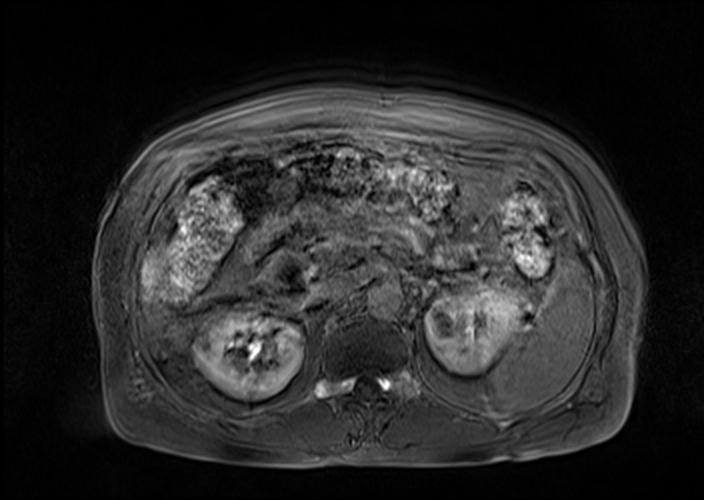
Preoperative liver MRI, hepatobiliary phase (gadoxetate), axial image.
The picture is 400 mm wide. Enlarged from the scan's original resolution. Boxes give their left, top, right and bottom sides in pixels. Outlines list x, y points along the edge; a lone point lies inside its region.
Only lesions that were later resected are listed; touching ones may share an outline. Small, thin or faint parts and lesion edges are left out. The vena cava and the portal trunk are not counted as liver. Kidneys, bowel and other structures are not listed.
The liver is seen at (154, 258). The spleen is seen at outline (568, 280) (577, 284) (587, 304) (587, 331) (575, 369) (545, 395) (510, 403) (509, 399) (498, 395) (496, 374) (506, 363) (506, 358) (536, 331) (546, 308) (554, 303). The right paraspinal musculature is seen at (312, 425). The left paraspinal musculature lies at (424, 423).
No resected lesion lies on this slice.